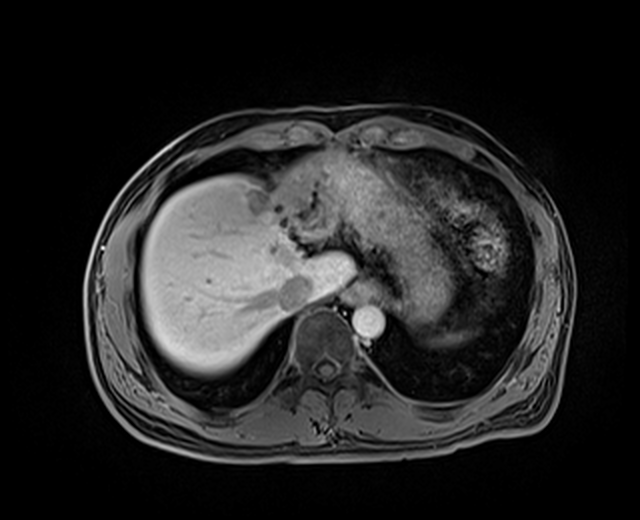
Liver MRI in the hepatobiliary phase after gadoxetic acid, axial slice.
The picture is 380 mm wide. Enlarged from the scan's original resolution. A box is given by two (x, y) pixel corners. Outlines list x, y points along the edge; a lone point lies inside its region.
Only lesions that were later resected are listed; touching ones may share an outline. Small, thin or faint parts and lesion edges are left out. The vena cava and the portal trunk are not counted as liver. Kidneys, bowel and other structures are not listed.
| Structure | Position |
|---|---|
| liver | (140, 174)-(355, 375) |
| lesion | (244, 188)-(271, 217); measuring 18 mm on this slice; darker than the surrounding parenchyma |